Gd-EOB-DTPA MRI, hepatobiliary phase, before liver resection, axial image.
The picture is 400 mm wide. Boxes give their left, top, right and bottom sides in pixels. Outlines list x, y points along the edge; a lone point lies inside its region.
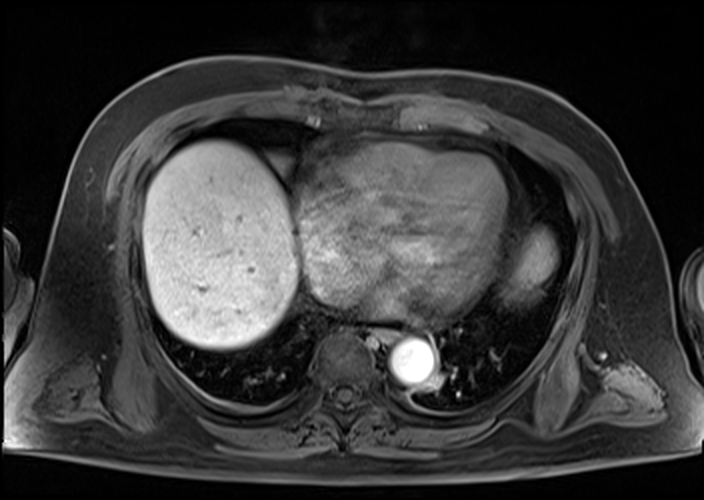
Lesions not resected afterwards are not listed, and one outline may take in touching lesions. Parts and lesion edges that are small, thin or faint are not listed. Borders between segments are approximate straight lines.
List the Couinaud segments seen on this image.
Segments IV, VII and VIII.
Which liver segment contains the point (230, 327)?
Segment VII.
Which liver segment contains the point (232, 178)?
Segment IV.